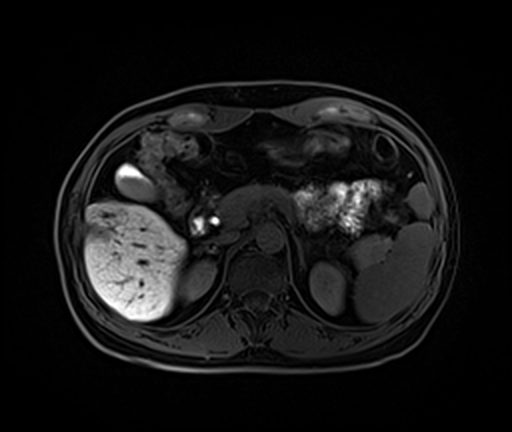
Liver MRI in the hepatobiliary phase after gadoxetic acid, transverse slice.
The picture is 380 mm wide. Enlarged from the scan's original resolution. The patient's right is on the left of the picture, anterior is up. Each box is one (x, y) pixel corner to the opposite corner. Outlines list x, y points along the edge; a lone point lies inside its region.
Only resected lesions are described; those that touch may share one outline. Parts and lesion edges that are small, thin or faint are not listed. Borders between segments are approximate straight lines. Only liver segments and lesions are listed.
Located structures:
- Segment V: outline 108,200 143,206 157,214 183,242 181,255 86,265 86,210 92,204 101,204
- Segment VI: outline 162,258 179,258 179,261 175,266 169,307 153,319 130,319 108,305 94,289 86,267 88,264
- Focal liver lesion: outline 92,226 101,226 102,228 111,228 113,230 113,235 111,237 94,237 90,233 90,228; lying in segment V; measuring 18 mm on this slice; hypointense to the surrounding liver